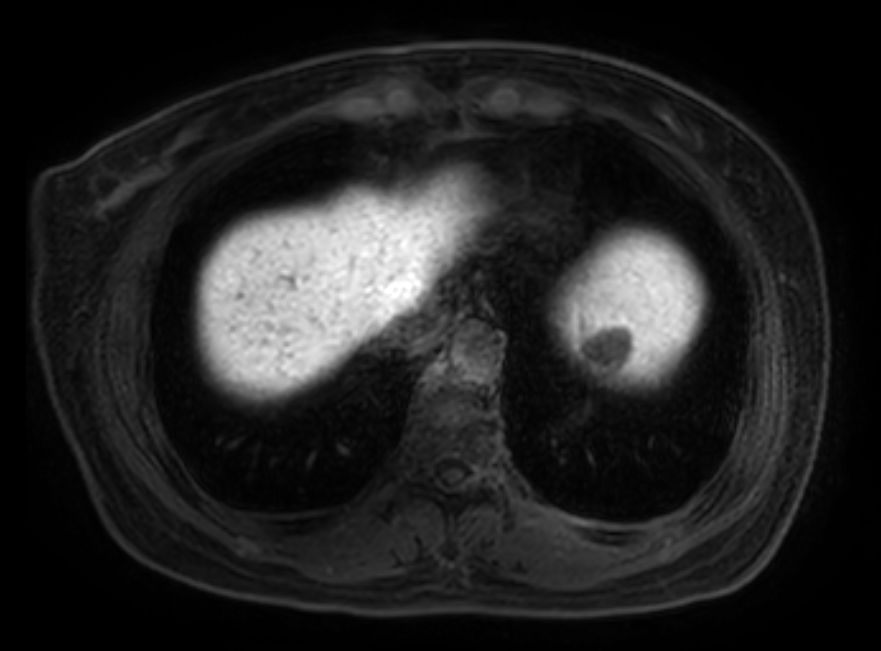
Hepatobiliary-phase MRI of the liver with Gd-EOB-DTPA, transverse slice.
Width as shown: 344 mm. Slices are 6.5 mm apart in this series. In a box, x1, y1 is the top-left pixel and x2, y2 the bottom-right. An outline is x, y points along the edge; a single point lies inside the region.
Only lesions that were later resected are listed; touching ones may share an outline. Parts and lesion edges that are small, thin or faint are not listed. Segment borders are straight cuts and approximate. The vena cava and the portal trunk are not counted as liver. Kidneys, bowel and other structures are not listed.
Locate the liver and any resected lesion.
The liver is seen at outline 451,168 472,169 481,176 483,210 468,237 425,280 408,306 325,369 283,392 245,393 216,374 201,338 200,285 210,257 226,237 251,220 320,207 350,191 413,199 and outline 632,228 663,232 687,249 698,268 701,302 686,342 666,367 646,382 621,383 600,376 569,344 559,299 595,250 611,236. The lesion lies at outline 600,327 625,328 633,342 633,351 626,362 612,373 598,371 584,360 584,343, in segment 2, 21 mm across on this slice, hypointense to the surrounding liver.